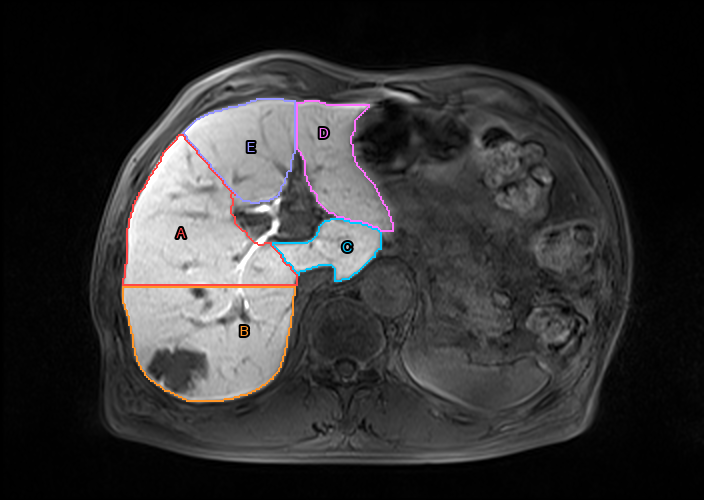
Hepatobiliary-phase MRI of the liver with Gd-EOB-DTPA, axial slice, with regions outlined and lettered.
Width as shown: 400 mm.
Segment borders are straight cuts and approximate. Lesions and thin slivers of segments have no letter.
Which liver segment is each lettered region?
A: S5
B: S6
C: S1
D: S3
E: S4